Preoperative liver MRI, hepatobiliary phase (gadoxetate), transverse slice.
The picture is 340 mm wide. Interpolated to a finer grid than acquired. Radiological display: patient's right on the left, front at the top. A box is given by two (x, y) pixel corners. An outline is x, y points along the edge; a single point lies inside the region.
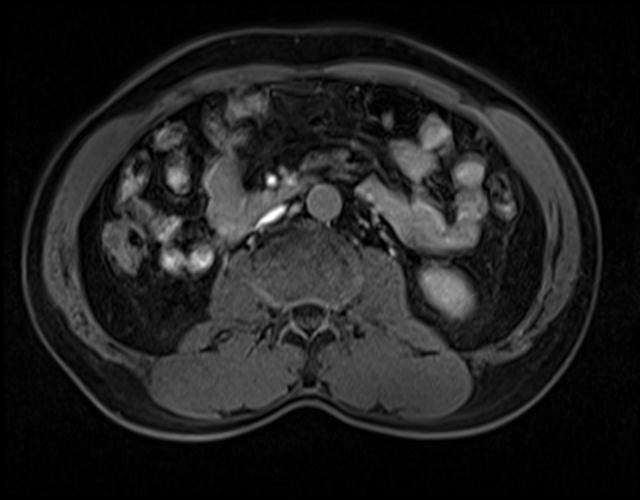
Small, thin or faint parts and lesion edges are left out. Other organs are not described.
The right back muscle group (paraspinal) is seen at (152, 336)-(305, 413). The left back muscle group (paraspinal) is seen at (322, 334)-(469, 419).